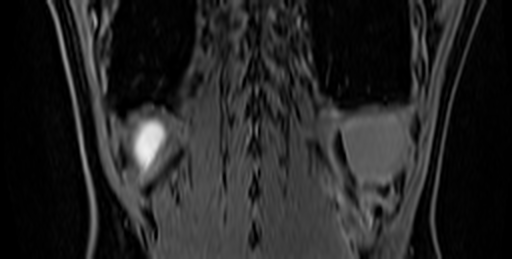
Gadoxetic acid (Gd-EOB-DTPA) enhanced liver MRI, hepatobiliary phase, coronal reformat.
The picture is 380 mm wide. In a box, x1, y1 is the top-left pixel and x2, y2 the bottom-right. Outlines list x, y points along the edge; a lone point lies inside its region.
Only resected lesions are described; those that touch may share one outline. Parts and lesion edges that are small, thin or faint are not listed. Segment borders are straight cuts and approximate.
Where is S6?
x1=132 y1=121 x2=165 y2=165.
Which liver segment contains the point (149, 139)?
S6.
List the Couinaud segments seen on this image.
S6.